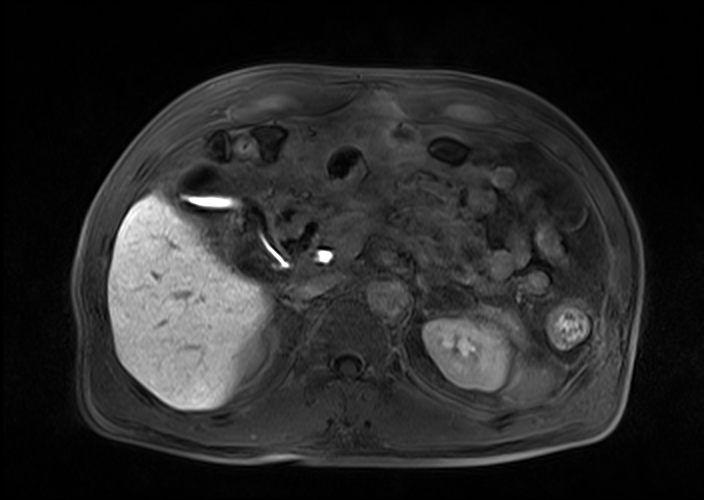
Hepatobiliary-phase MRI of the liver with Gd-EOB-DTPA, axial slice.
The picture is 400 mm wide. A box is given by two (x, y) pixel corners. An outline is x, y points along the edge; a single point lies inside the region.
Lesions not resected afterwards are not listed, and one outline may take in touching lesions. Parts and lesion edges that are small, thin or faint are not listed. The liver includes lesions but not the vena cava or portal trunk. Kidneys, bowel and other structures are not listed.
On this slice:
- Liver: outline (148, 196) (165, 202) (180, 220) (189, 224) (218, 264) (257, 286) (261, 292) (265, 306) (263, 315) (253, 335) (237, 354) (235, 379) (229, 393) (213, 407) (180, 409) (166, 403) (124, 367) (116, 351) (108, 303) (114, 246) (120, 226) (132, 206)
- Spleen: outline (528, 372) (549, 372) (551, 374) (549, 387) (544, 389) (543, 393) (531, 397) (520, 397) (516, 395) (516, 382) (521, 382)
- Right back muscle group (paraspinal): (286, 415)
- Left back muscle group (paraspinal): (408, 420)